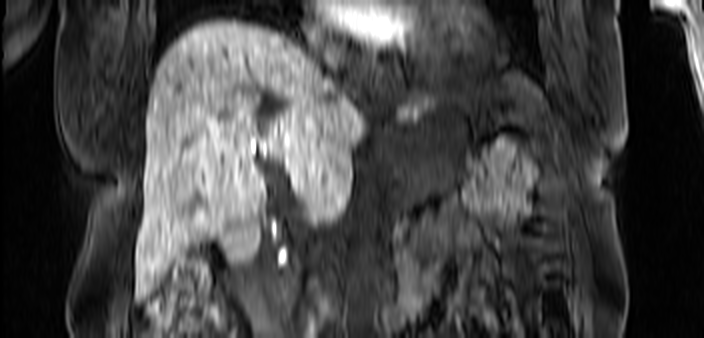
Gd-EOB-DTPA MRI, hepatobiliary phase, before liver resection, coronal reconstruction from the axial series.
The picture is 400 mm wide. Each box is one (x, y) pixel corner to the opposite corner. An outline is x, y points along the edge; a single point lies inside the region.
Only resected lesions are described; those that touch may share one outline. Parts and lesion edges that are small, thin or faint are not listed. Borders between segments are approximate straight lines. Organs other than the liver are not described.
{"segment I (caudate lobe)": "outline 331,121 339,122 339,130 351,148 351,199 338,221 331,221 328,226 311,226 298,215 306,207 292,188 290,175 294,164 304,164 307,158 314,157", "segment II (left lateral section, superior)": "outline 329,84 341,95 350,95 357,109 365,112 365,125 354,147 346,141 340,130 340,122 332,120 324,109 336,98 334,90 328,88 and box (398, 100) to (437, 120)", "segment IV (left medial section)": "outline 253,21 276,26 303,48 333,90 323,107 331,120 321,146 304,163 274,157 274,143 288,138 274,80 256,72 262,54 248,46", "segment V (right anterior section, inferior)": "outline 279,163 293,167 290,174 284,168 265,170 266,210 258,216 228,216 218,237 199,237 191,242 185,257 173,258 153,281 153,289 142,300 134,299 134,249 144,209 144,164", "segment VIII (right anterior section, superior)": "outline 215,16 242,16 251,22 247,46 259,48 261,54 255,72 272,79 269,88 279,96 275,104 287,138 273,143 271,151 279,162 144,163 148,96 158,59 187,26 212,21"}
No lesion that was later resected is cut by this slice.